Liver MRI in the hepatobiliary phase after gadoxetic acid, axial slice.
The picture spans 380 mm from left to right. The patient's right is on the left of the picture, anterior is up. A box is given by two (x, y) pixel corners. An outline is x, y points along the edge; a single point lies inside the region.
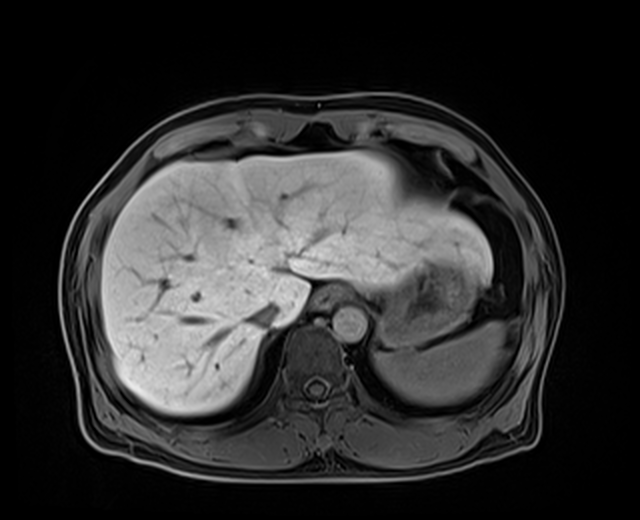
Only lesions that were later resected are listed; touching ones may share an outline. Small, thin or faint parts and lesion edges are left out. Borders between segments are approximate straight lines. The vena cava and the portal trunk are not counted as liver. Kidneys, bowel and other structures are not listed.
The liver lies at (102, 150)-(493, 417). Spleen: outline (494, 324) (503, 328) (503, 339) (491, 375) (481, 389) (457, 399) (420, 401) (408, 397) (384, 375) (376, 361) (376, 358) (425, 356) (479, 336).